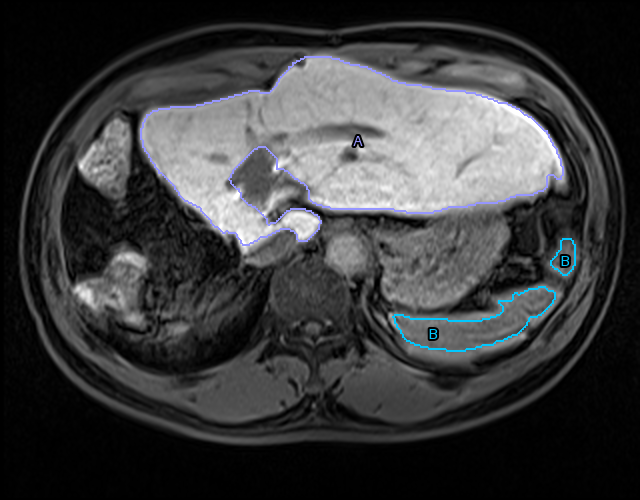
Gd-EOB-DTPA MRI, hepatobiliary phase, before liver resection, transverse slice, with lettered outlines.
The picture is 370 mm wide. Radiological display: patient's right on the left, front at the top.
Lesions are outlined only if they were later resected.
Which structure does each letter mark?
A: liver
B: spleen